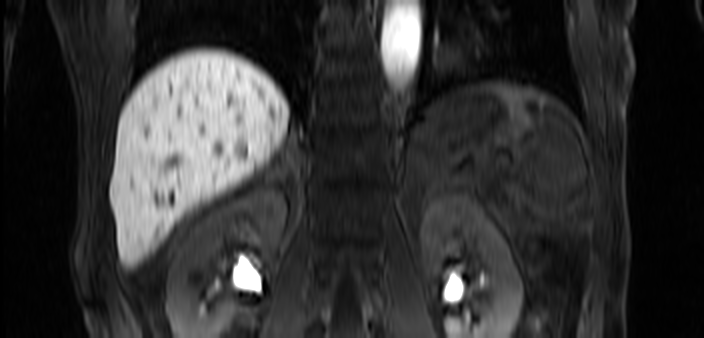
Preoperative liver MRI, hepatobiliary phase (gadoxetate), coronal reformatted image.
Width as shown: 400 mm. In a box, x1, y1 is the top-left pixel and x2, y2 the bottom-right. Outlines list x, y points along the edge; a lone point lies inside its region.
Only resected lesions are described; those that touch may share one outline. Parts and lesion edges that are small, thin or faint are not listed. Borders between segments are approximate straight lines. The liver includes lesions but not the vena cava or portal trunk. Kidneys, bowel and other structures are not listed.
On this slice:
- Liver: x1=110 y1=48 x2=291 y2=268
- Spleen: x1=532 y1=106 x2=585 y2=194
No resected lesion lies on this slice.